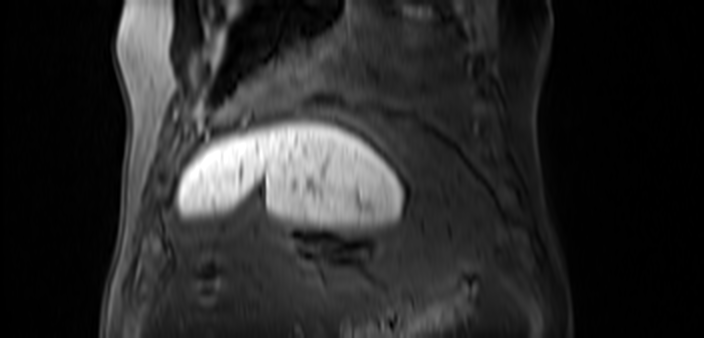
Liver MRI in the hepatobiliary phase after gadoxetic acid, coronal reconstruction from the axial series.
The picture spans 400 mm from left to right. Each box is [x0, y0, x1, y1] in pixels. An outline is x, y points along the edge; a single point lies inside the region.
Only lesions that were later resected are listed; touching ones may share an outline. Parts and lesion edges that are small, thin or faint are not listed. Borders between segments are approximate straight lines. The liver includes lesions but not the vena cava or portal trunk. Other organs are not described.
{"liver": "[176, 121, 405, 237]"}